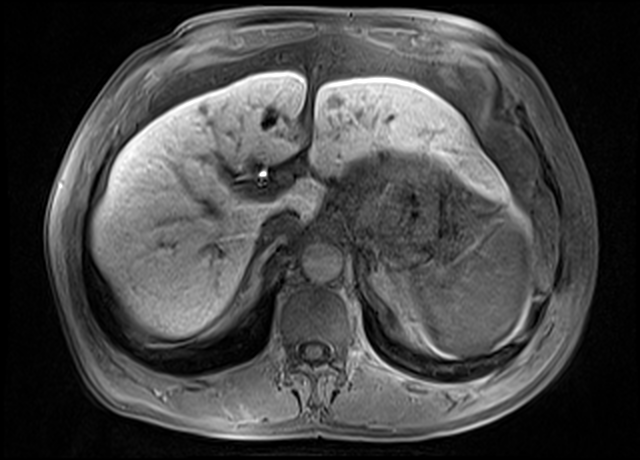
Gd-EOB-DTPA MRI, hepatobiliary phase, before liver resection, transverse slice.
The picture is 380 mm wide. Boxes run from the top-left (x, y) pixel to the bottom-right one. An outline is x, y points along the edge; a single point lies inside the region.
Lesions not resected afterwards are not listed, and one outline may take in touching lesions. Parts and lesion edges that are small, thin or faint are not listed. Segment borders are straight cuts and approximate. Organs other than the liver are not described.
{"Couinaud segment I": "outline 302,178 313,178 323,186 321,201 315,213 309,219 302,219 289,207 270,209 272,202 275,202 290,188 293,188 294,184", "Couinaud segment III": "outline 352,78 411,82 451,106 465,122 479,151 501,176 507,197 482,193 443,159 427,151 382,147 350,159 335,173 320,173 310,159 316,137 316,94 324,84", "Couinaud segment IV": "outline 264,72 293,72 305,80 305,101 295,118 295,139 299,147 279,161 266,161 250,153 230,110 218,95 218,90", "Couinaud segment VII": "outline 110,182 135,184 210,208 263,218 233,293 217,315 199,329 185,335 164,335 142,327 130,315 110,278 102,271 94,251 94,218", "Couinaud segment VIII": "outline 210,92 217,92 229,110 251,154 241,163 222,161 217,175 227,191 238,200 267,204 269,211 263,217 210,207 135,183 110,181 120,152 134,136 172,108"}
No resected lesion lies on this slice.